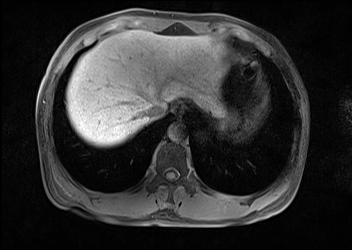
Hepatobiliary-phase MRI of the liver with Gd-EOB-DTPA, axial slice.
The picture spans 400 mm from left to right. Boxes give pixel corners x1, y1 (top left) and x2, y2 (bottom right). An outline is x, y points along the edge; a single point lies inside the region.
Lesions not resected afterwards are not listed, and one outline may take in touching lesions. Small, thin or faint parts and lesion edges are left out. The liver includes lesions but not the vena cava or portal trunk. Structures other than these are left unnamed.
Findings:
- Liver: outline 130,30 142,30 162,36 208,36 219,41 224,47 227,64 218,88 224,114 216,116 192,98 178,96 166,102 166,108 155,102 141,112 147,121 118,142 97,144 86,139 74,126 67,104 67,89 73,71 78,61 102,41